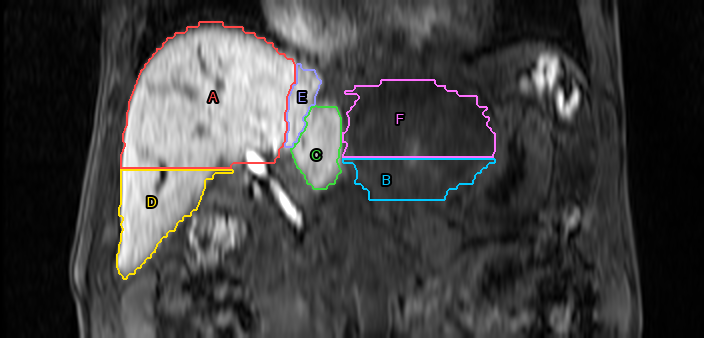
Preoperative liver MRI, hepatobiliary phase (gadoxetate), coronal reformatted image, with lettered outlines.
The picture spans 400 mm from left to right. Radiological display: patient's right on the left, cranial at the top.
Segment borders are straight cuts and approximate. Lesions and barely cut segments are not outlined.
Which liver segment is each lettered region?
A: Couinaud segment VIII
B: Couinaud segment III
C: Couinaud segment I
D: Couinaud segment V
E: Couinaud segment IV
F: Couinaud segment II